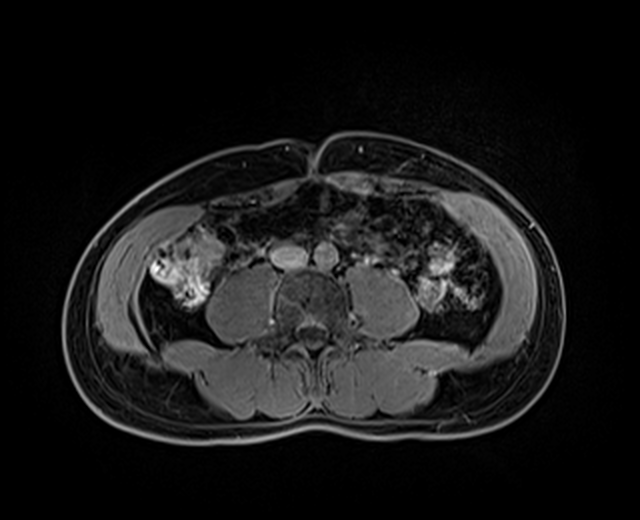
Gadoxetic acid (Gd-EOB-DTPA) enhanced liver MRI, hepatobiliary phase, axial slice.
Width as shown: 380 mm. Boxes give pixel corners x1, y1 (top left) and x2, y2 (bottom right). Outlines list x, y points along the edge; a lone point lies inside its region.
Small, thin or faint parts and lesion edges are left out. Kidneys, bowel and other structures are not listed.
The right paraspinal musculature is seen at outline 242,354 253,354 267,360 270,376 280,364 293,364 301,376 303,403 291,413 268,413 258,407 245,417 238,417 216,403 198,385 198,376 204,370. The left paraspinal musculature is seen at outline 364,350 401,354 420,372 431,376 431,393 399,411 388,411 383,407 361,413 336,411 328,403 328,366 334,358 353,362 356,354.